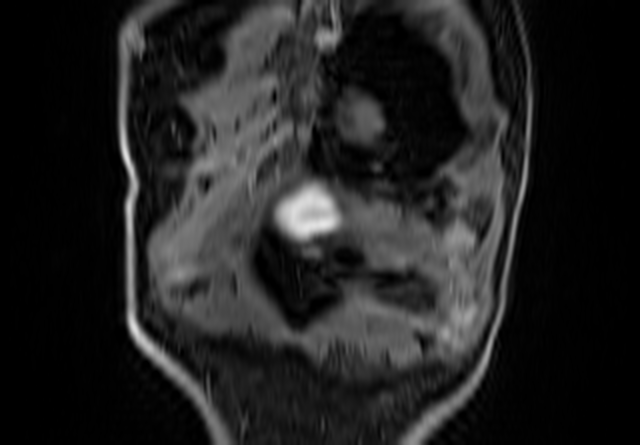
Gd-EOB-DTPA MRI, hepatobiliary phase, before liver resection, coronal reformatted image.
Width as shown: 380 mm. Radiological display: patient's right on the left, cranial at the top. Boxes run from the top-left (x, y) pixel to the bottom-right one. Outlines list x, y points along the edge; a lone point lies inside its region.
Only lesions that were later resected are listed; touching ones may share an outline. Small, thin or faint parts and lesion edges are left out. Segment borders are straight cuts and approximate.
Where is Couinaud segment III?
Outline 301,192 324,192 333,203 337,221 328,232 314,232 312,237 291,237 280,226 276,216 278,208.
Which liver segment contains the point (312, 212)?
Couinaud segment III.
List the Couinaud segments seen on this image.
Couinaud segment III.